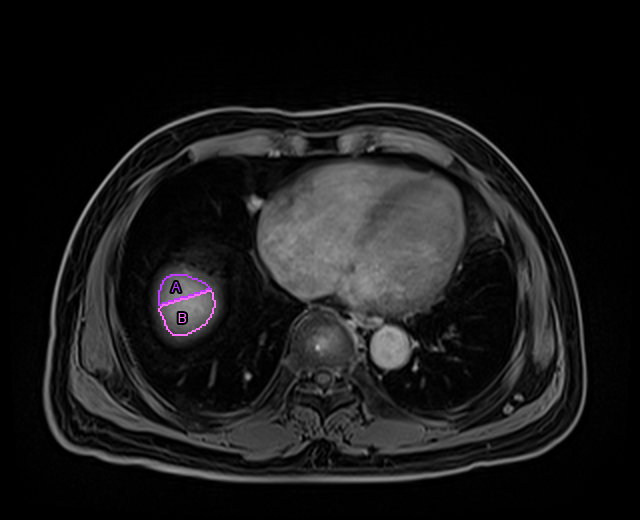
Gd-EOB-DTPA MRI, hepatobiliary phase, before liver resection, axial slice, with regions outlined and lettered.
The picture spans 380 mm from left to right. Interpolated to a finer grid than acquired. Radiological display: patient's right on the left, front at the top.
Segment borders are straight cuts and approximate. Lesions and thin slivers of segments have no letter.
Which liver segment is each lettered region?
A: segment VIII (right anterior section, superior)
B: segment VII (right posterior section, superior)